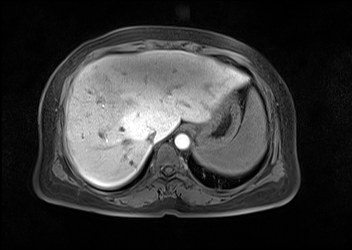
Hepatobiliary-phase MRI of the liver with Gd-EOB-DTPA, axial image.
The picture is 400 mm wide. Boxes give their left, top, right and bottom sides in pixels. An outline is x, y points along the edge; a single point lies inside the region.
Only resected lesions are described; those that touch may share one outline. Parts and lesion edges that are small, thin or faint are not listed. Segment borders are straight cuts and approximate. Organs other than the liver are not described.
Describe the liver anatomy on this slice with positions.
Segment I (caudate lobe) is seen at left=153, top=115, right=180, bottom=143. Segment II (left lateral section, superior): left=166, top=49, right=250, bottom=123. Segment IV (left medial section) is seen at outline (159, 49) (165, 50) (166, 115) (160, 117) (152, 125) (99, 60) (99, 58) (105, 56) (130, 55). Segment VII (right posterior section, superior) lies at left=65, top=136, right=151, bottom=189. Segment VIII (right anterior section, superior): outline (98, 59) (152, 126) (153, 130) (149, 135) (140, 138) (78, 144) (65, 142) (65, 103) (68, 91) (81, 69).
This slice passes through no resected lesion.